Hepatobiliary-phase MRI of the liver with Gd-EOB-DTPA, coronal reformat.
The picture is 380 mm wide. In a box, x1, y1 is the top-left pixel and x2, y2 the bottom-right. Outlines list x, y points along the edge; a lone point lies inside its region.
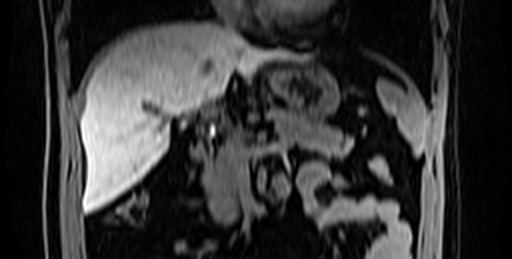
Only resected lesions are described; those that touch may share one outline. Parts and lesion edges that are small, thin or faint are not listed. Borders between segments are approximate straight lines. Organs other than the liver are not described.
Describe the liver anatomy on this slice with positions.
S2 occupies outline 240,37 253,49 265,49 267,53 270,49 283,49 285,53 293,53 295,57 303,57 303,59 264,60 262,64 257,65 250,76 243,76 240,72 236,72. S4 occupies x1=206 y1=24 x2=239 y2=100. S5 occupies x1=80 y1=113 x2=169 y2=209. S8: x1=84 y1=24 x2=209 y2=113.
No resected lesion lies on this slice.